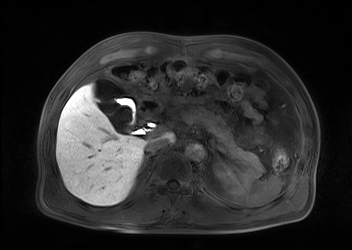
Preoperative liver MRI, hepatobiliary phase (gadoxetate), transverse slice.
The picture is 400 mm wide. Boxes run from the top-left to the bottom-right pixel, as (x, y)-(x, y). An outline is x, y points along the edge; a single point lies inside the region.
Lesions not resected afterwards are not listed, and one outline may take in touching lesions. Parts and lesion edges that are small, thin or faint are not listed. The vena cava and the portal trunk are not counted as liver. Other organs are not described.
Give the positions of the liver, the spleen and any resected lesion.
Liver: outline (88, 85) (91, 86) (92, 96) (96, 106) (108, 119) (114, 130) (118, 134) (131, 136) (144, 142) (141, 160) (127, 194) (118, 202) (108, 205) (92, 204) (73, 194) (64, 182) (56, 157) (57, 131) (61, 113) (72, 95) (80, 88). The spleen occupies outline (270, 178) (276, 178) (278, 185) (280, 186) (280, 189) (278, 190) (275, 196) (269, 198) (268, 200) (258, 202) (257, 204) (251, 204) (250, 202) (248, 202) (245, 197) (247, 196) (248, 190) (251, 188) (253, 183) (265, 182).
No resected lesion lies on this slice.